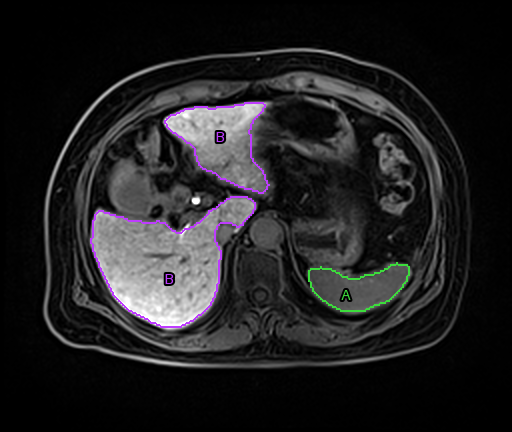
Gd-EOB-DTPA MRI, hepatobiliary phase, before liver resection, transverse slice, with regions outlined and lettered.
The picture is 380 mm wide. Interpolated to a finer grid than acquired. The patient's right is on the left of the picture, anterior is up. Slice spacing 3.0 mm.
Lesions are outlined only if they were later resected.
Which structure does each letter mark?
A: spleen
B: liver